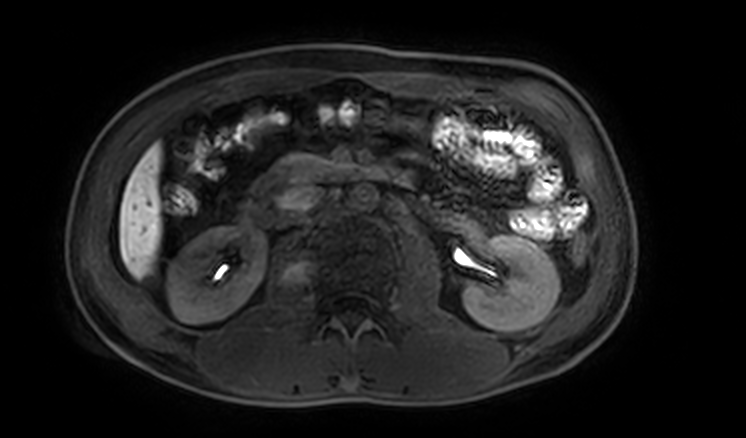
Gadoxetic acid (Gd-EOB-DTPA) enhanced liver MRI, hepatobiliary phase, axial image.
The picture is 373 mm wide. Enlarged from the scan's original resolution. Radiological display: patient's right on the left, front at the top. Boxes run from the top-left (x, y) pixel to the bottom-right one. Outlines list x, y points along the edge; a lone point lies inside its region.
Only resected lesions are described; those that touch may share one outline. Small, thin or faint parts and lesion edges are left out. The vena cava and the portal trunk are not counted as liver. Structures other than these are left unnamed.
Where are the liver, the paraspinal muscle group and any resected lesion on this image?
The liver lies at (120, 140) to (157, 285). The right paraspinal muscle group occupies (196, 320) to (345, 393). The left paraspinal muscle group is seen at (356, 330) to (507, 393).